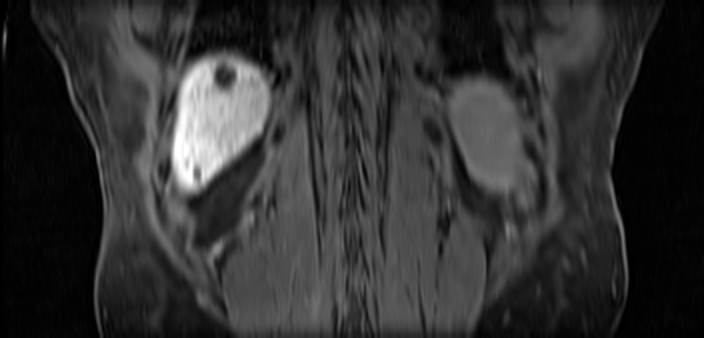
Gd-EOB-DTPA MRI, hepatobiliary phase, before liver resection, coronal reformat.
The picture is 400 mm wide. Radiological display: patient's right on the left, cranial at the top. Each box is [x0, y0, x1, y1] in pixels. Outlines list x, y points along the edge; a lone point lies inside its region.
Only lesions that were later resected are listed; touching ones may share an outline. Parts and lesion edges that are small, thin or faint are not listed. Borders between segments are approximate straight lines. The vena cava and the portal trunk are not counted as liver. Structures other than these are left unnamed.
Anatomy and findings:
- Liver: outline 211,53 234,53 237,58 248,58 251,67 265,80 269,98 263,130 251,138 237,157 223,163 207,180 204,189 177,189 172,167 172,138 178,109 176,96 192,64 206,63
- Spleen: outline 474,85 485,85 501,96 511,128 511,162 502,184 491,184 474,172 458,135 458,112 462,109 458,96